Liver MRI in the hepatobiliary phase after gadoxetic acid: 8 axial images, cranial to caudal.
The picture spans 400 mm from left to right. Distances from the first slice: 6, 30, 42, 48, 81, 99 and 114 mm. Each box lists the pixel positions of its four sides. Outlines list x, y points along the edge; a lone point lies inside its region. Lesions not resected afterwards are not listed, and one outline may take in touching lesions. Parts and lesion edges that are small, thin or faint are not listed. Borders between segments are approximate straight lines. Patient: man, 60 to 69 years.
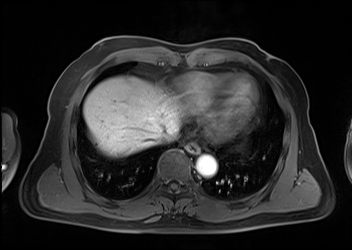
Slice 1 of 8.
Shows segments 4, 7 and 8.
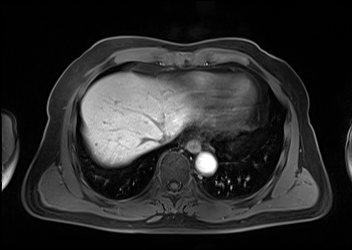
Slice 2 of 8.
Shows segments 2, 4, 7 and 8.
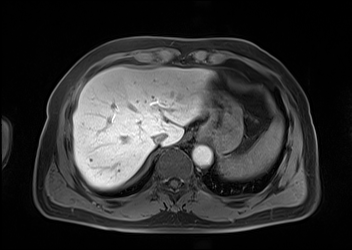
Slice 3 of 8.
Shows segments 1, 2, 4, 7 and 8. Lesion at left=177, top=94, right=185, bottom=104, in segment 2, 14 mm across on this slice.
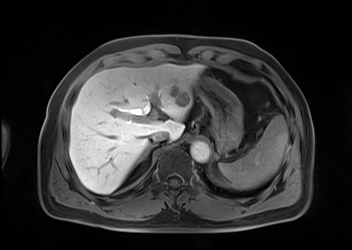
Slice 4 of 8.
Shows segments 1, 2, 4, 7 and 8. Lesion at left=170, top=84, right=190, bottom=106, lying in segment 2, longest diameter 30 mm here, hypointense to the surrounding liver.
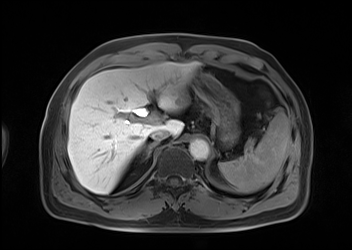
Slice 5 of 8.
Shows segments 1, 3, 4, 7 and 8. Lesion at left=175, top=91, right=190, bottom=107, located in segment 3, longest diameter 19 mm here, darker than the surrounding parenchyma.
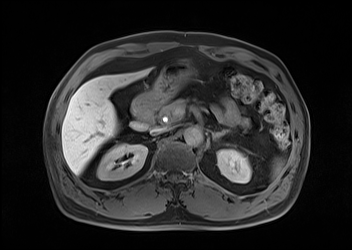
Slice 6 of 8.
Shows segments 4, 5 and 6.
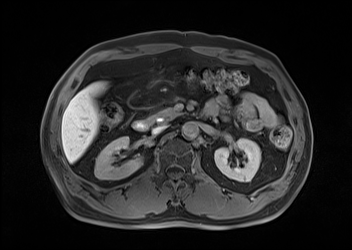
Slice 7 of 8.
Shows segments 5 and 6.
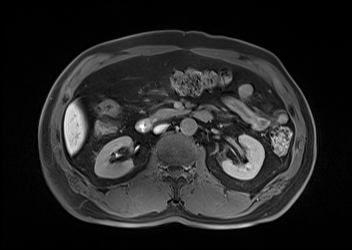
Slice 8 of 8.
Shows the liver.
Impression: lesion in segment 2, partly also segment 3, up to 30 mm across; later resected. Histology of the resected specimen: hepatic metastasis.